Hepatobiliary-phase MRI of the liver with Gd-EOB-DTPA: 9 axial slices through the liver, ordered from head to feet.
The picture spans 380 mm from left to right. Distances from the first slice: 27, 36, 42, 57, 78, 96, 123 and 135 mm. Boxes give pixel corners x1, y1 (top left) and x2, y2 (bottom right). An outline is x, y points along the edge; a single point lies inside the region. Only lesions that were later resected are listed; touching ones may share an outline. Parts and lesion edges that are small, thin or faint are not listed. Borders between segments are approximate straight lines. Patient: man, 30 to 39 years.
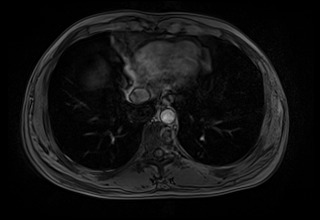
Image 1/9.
Seen here: segment 8.
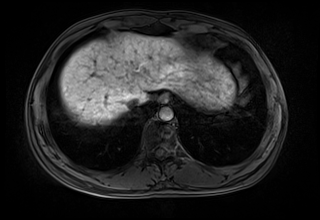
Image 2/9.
Seen here: segments 1, 2, 4, 7 and 8.
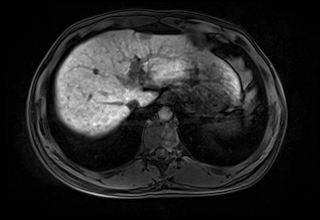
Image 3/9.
Seen here: segments 1, 3, 4, 7 and 8. Focal liver lesion at x1=139 y1=34 x2=151 y2=39, located in segment 3, 16 mm across on this slice, hypointense relative to the liver.
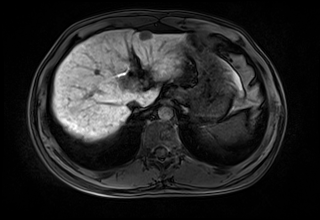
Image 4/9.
Seen here: segments 1, 3, 4, 7 and 8. Focal liver lesion at x1=139 y1=31 x2=152 y2=40, in segment 3, longest diameter 17 mm here, darker than the surrounding parenchyma.
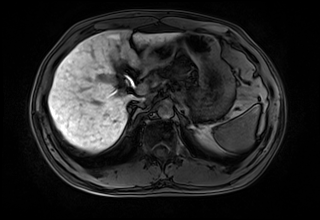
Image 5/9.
Seen here: segments 3, 4, 5 and 6.
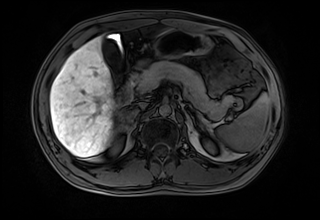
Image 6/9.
Seen here: segments 5 and 6.
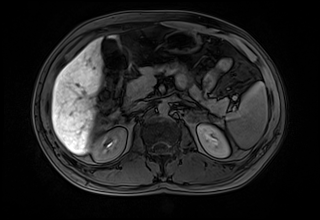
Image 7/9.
Seen here: segments 5 and 6.
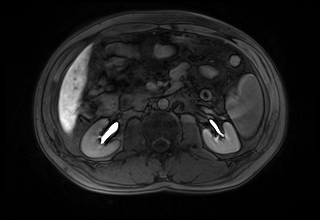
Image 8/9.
Seen here: the liver.
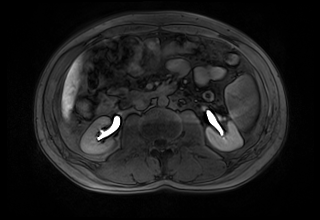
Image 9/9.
Seen here: the liver.
Impression: focal liver lesion in segment 3, up to 17 mm across; later resected. Histology of the resected specimen: hepatocellular carcinoma. Non-tumoral liver on pathology: fibrosis or cirrhosis.